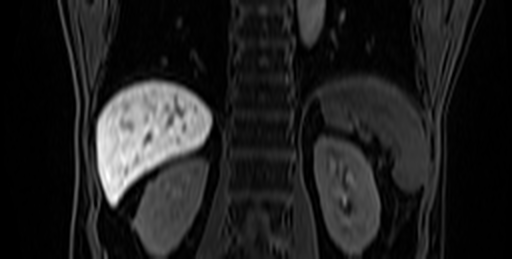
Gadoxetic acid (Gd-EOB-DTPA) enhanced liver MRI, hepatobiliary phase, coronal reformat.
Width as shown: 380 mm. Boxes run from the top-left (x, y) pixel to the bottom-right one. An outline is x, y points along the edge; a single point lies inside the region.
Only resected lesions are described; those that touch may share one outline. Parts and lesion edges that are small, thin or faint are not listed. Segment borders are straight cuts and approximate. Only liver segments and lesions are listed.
Segment 6 is seen at (96, 121) to (209, 205). Segment 7 is seen at (100, 81) to (211, 121).